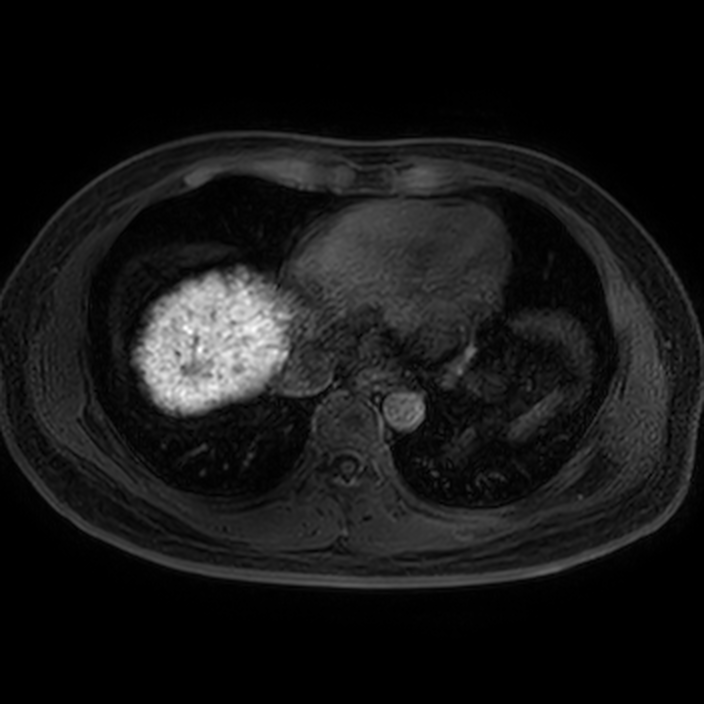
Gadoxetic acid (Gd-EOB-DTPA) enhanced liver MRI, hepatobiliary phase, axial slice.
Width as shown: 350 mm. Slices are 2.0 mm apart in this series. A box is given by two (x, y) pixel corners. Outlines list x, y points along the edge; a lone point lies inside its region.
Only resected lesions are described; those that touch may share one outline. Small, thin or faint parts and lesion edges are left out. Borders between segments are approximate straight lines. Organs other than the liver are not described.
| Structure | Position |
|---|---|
| segment IV | (242, 320) |
| segment VIII | (183, 371) |
No lesion that was later resected is cut by this slice.